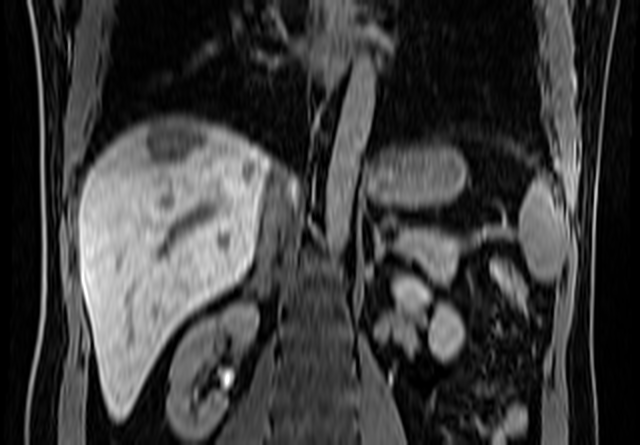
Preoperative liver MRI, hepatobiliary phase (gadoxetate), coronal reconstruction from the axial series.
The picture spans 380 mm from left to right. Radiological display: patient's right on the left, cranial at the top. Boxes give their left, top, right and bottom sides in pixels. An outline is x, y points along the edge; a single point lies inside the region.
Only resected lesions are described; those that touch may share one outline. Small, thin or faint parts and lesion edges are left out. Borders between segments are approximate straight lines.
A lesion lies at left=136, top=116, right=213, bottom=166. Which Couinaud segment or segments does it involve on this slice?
Couinaud segments VII and VIII.
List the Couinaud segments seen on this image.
Couinaud segments V, VI, VII and VIII.
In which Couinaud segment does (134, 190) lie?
Couinaud segment VIII.
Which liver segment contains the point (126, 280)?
Couinaud segment V.
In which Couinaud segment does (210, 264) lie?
Couinaud segment VI.